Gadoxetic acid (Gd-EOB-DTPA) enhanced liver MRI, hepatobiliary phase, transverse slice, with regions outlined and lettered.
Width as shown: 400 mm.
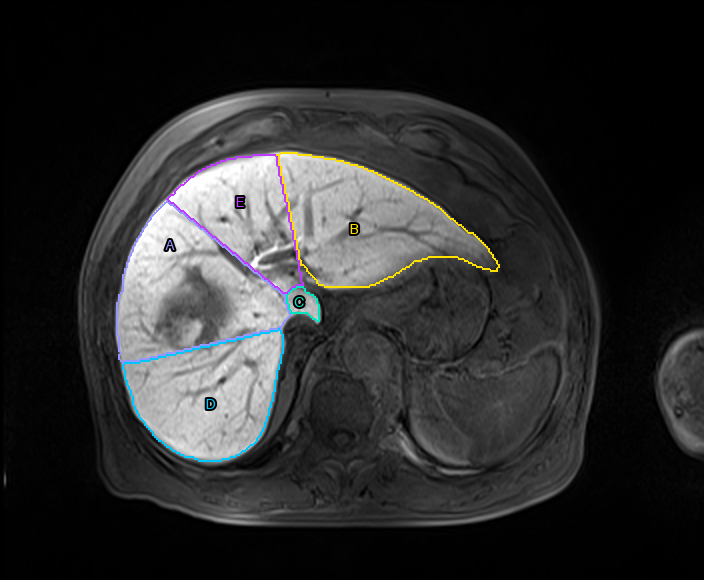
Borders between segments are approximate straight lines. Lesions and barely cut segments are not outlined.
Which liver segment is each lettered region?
A: segment VIII
B: segment II
C: segment I
D: segment VII
E: segment IV